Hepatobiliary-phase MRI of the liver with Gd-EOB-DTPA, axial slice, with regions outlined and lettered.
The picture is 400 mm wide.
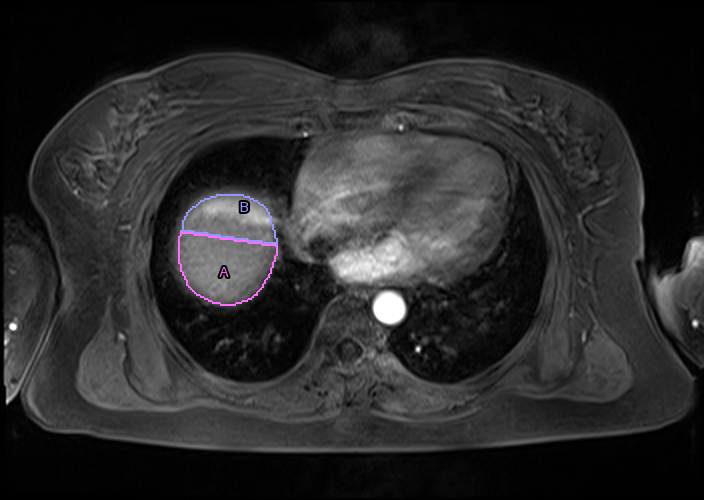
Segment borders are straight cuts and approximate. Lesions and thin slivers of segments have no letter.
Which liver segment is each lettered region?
A: Couinaud segment VII
B: Couinaud segment VIII